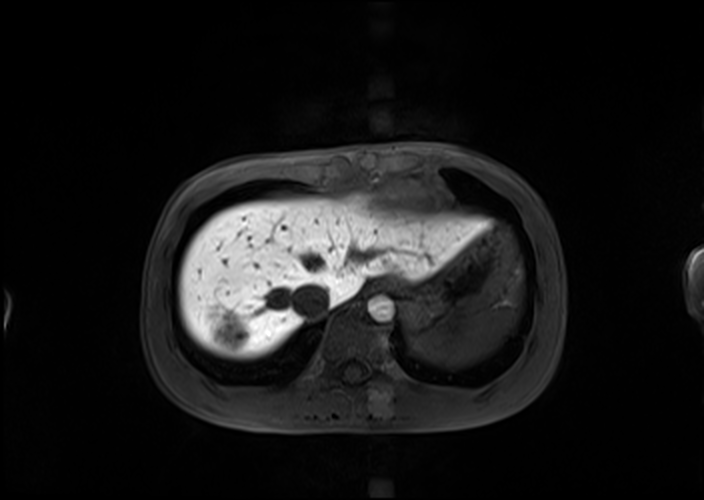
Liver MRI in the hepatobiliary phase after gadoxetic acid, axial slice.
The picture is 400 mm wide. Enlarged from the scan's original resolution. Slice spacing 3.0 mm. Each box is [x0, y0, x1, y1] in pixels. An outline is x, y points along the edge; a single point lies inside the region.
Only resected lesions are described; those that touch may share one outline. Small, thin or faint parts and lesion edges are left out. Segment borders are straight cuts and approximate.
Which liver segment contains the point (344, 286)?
Segment I.
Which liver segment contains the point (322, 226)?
Segment IV.
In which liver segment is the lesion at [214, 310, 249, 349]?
Segment VII.
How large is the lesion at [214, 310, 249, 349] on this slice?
About 23 mm.
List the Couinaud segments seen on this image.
Segments I, II, IV, VII and VIII.
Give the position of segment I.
Outline 338,272 351,272 359,276 363,280 363,285 353,299 345,303 338,303 333,309 330,309 328,307 330,292 322,282 326,276.